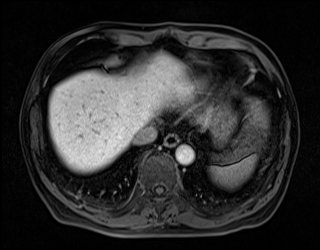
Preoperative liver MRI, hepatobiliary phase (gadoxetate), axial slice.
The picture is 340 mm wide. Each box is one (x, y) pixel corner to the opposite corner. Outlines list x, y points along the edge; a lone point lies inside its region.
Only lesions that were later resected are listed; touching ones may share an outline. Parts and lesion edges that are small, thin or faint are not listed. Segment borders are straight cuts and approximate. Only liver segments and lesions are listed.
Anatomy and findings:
- Segment II (left lateral section, superior): (169, 83)
- Segment IV (left medial section): (124, 94)
- Segment VII (right posterior section, superior): (84, 152)
- Segment VIII (right anterior section, superior): (72, 113)
No lesion that was later resected is cut by this slice.